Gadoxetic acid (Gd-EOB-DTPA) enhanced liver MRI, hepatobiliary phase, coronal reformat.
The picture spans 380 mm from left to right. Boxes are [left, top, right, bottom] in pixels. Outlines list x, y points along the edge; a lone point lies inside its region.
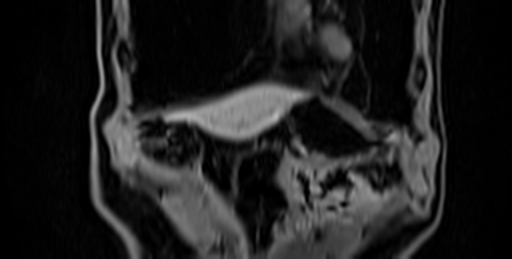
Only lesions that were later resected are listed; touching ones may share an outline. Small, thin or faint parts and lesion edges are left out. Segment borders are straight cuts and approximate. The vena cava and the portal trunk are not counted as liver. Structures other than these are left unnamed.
{"liver": "outline 251,85 284,85 287,89 300,89 307,95 302,100 295,100 273,124 261,128 254,137 244,137 242,141 233,141 231,137 219,137 217,133 202,128 194,120 174,120 172,116 173,113 183,113 185,109 195,109 197,105 207,105 209,101 218,101 239,89 248,89"}